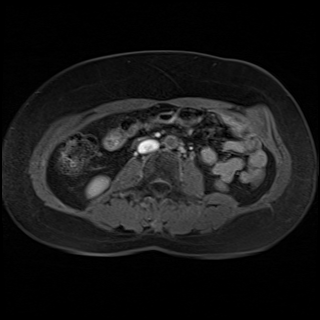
Hepatobiliary-phase MRI of the liver with Gd-EOB-DTPA, axial image.
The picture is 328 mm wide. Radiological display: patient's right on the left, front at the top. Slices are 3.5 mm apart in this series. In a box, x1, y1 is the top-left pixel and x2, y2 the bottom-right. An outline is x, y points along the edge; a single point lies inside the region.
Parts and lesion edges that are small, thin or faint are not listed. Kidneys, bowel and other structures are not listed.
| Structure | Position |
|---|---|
| right paraspinal muscle group | outline 111,199 125,201 130,207 138,206 141,210 145,208 150,209 152,217 150,224 141,225 141,230 137,231 122,225 106,228 93,221 90,217 91,213 100,207 109,206 |
| left paraspinal muscle group | outline 179,205 207,208 223,205 229,209 229,215 217,228 211,226 204,232 201,232 198,228 184,232 171,232 170,228 166,226 167,222 163,220 163,213 168,206 |